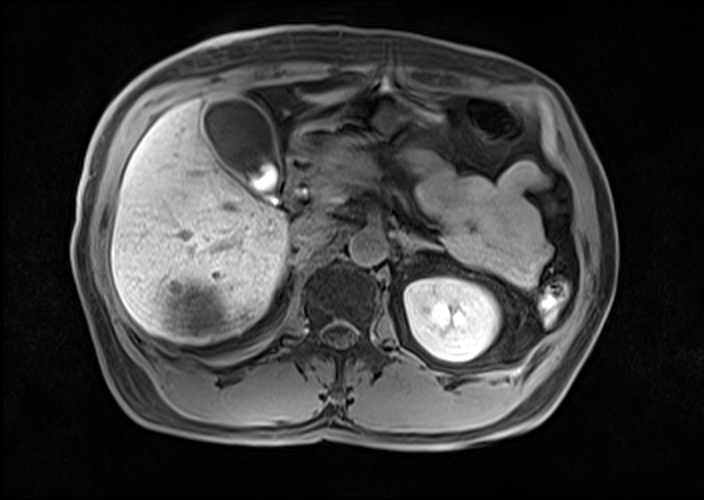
Preoperative liver MRI, hepatobiliary phase (gadoxetate), transverse slice.
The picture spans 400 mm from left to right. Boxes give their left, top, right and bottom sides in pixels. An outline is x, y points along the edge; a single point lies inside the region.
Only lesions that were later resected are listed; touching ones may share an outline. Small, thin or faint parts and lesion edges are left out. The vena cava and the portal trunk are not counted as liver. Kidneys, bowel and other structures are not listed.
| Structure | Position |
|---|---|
| liver | outline (210, 92) (215, 92) (215, 99) (203, 110) (203, 131) (217, 163) (252, 198) (283, 214) (285, 251) (265, 311) (241, 333) (192, 345) (148, 333) (132, 317) (114, 281) (112, 238) (124, 174) (144, 136) (166, 112) and outline (338, 88) (355, 88) (355, 91) (349, 95) (346, 95) (345, 97) (342, 97) (341, 99) (338, 99) (337, 101) (334, 101) (333, 103) (320, 103) (319, 101) (302, 99) (302, 94) (325, 94) (326, 92) (337, 90) |
| right back muscle group (paraspinal) | outline (314, 360) (333, 364) (331, 379) (319, 394) (319, 405) (307, 415) (291, 419) (240, 419) (196, 413) (178, 403) (168, 387) (174, 374) (207, 378) (218, 388) (225, 388) (274, 362) (291, 362) (298, 372) (303, 372) (312, 367) |
| left back muscle group (paraspinal) | outline (358, 360) (371, 374) (370, 388) (384, 366) (399, 364) (431, 378) (448, 392) (466, 384) (505, 384) (509, 395) (497, 409) (471, 421) (433, 427) (368, 427) (352, 421) (346, 413) (356, 401) (348, 395) (346, 372) |
| liver lesion | outline (180, 278) (207, 282) (221, 290) (229, 310) (229, 321) (221, 335) (180, 339) (166, 331) (162, 321) (162, 296) (166, 286); 42 mm across on this slice; darker than the surrounding parenchyma |